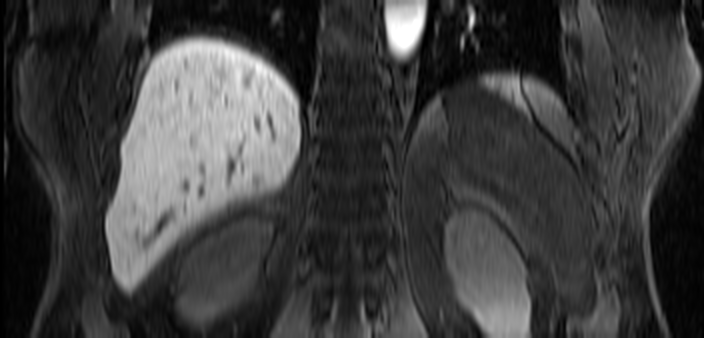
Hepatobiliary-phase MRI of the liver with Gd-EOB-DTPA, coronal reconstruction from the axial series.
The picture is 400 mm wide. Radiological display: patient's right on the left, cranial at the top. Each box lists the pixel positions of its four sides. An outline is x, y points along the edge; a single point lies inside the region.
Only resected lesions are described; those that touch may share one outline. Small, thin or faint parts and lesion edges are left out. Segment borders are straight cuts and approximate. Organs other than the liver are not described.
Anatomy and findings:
- S6: outline (123, 153) (299, 153) (299, 157) (281, 194) (271, 194) (268, 200) (237, 200) (214, 216) (206, 216) (173, 242) (137, 281) (137, 289) (127, 295) (114, 273) (106, 230)
- S7: outline (183, 42) (220, 42) (223, 48) (252, 53) (259, 63) (280, 74) (297, 107) (299, 152) (121, 153) (122, 143) (128, 141) (126, 133) (136, 101) (144, 80) (154, 67) (154, 59) (161, 53) (168, 53) (170, 48) (180, 48)